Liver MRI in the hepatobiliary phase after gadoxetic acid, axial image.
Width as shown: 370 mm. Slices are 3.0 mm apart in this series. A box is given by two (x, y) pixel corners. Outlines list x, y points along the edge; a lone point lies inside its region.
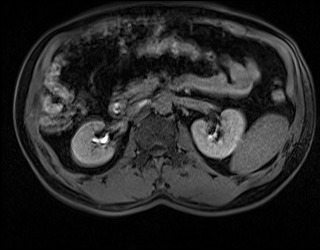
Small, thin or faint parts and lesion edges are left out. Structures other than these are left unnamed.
Spleen: outline (277, 115) (282, 117) (287, 123) (285, 135) (279, 146) (266, 161) (252, 170) (246, 172) (235, 171) (231, 167) (231, 161) (233, 160) (235, 151) (237, 150) (239, 144) (246, 137) (248, 131) (257, 122) (264, 118). Right paraspinal muscle group (erector spinae): outline (129, 165) (140, 171) (149, 166) (156, 172) (157, 176) (151, 184) (154, 189) (149, 196) (138, 198) (133, 195) (133, 201) (110, 201) (96, 198) (82, 187) (84, 181) (92, 179) (98, 179) (105, 185) (110, 174). The left paraspinal muscle group (erector spinae) occupies outline (166, 166) (175, 168) (192, 166) (213, 179) (217, 177) (230, 179) (237, 186) (242, 185) (243, 187) (231, 197) (218, 200) (196, 200) (181, 195) (175, 196) (170, 191) (170, 186) (162, 176) (164, 172) (163, 169).